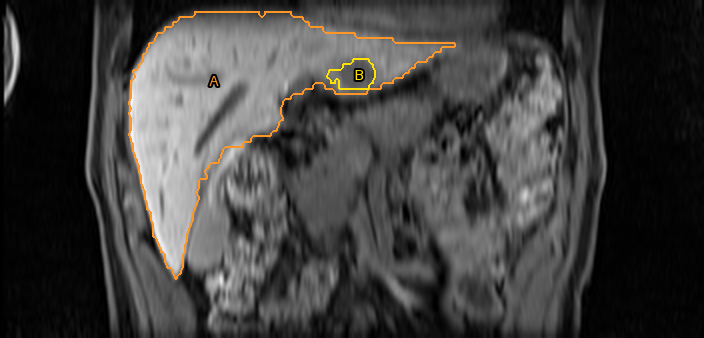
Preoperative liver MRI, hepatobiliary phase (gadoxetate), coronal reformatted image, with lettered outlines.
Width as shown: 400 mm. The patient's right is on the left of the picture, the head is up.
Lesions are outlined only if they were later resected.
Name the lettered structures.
A: liver
B: lesion (later resected)